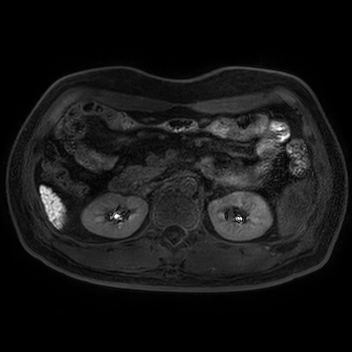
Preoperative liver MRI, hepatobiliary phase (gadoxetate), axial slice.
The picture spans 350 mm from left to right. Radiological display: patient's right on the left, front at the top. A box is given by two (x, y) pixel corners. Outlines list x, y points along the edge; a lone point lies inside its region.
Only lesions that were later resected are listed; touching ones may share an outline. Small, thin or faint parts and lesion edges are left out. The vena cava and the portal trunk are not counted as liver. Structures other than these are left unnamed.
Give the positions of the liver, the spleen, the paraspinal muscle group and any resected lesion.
Liver: outline (40, 184) (51, 189) (52, 193) (55, 194) (59, 202) (65, 208) (61, 229) (54, 227) (49, 221) (45, 206) (39, 192). The spleen occupies outline (298, 184) (306, 184) (306, 188) (308, 189) (308, 201) (306, 202) (305, 212) (292, 231) (281, 233) (280, 223) (278, 222) (281, 202) (289, 190). The right paraspinal muscle group occupies outline (144, 238) (148, 239) (152, 247) (155, 244) (170, 250) (170, 260) (166, 261) (161, 256) (158, 259) (161, 264) (156, 267) (102, 267) (80, 262) (71, 252) (72, 248) (120, 251) (135, 246). The left paraspinal muscle group occupies outline (206, 240) (218, 248) (227, 249) (229, 251) (243, 252) (260, 248) (271, 257) (270, 264) (263, 269) (251, 272) (222, 273) (218, 271) (193, 272) (189, 271) (182, 264) (176, 263) (177, 251) (186, 245) (194, 246) (196, 242).
No resected lesion lies on this slice.